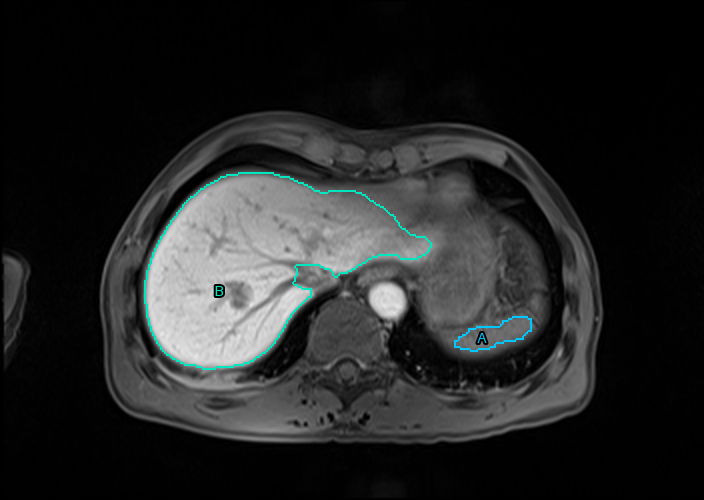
Preoperative liver MRI, hepatobiliary phase (gadoxetate), axial image, with regions outlined and lettered.
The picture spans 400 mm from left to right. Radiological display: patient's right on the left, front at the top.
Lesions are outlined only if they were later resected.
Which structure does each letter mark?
A: spleen
B: liver